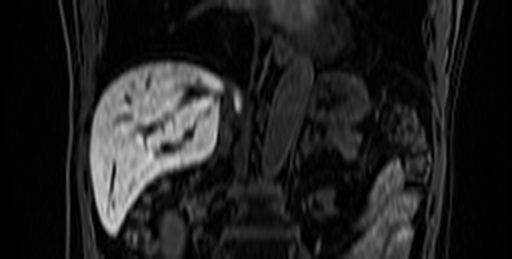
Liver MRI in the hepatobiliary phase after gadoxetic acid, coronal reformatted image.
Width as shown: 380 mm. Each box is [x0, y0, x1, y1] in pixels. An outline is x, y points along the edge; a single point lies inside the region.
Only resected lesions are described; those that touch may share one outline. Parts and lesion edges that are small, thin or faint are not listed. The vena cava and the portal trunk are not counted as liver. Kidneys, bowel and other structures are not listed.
Anatomy and findings:
- Liver: [90, 61, 221, 234]